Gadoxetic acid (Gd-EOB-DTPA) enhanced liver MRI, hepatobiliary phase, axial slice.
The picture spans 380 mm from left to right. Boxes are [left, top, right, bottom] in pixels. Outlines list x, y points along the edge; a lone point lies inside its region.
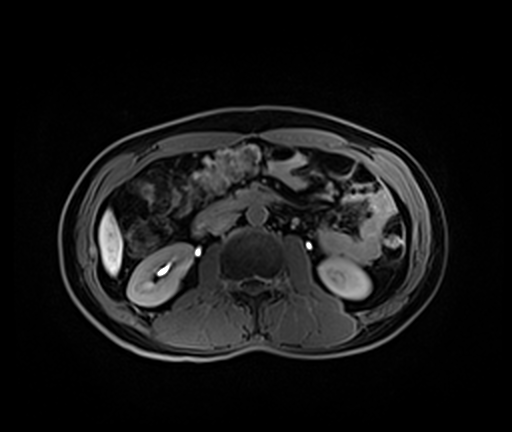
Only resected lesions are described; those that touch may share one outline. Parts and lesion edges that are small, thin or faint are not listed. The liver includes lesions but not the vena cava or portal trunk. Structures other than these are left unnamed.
The liver lies at [100, 212, 121, 273]. Right back muscle group (paraspinal): [154, 296, 251, 345]. The left back muscle group (paraspinal) occupies [262, 300, 355, 347].
No lesion that was later resected is cut by this slice.